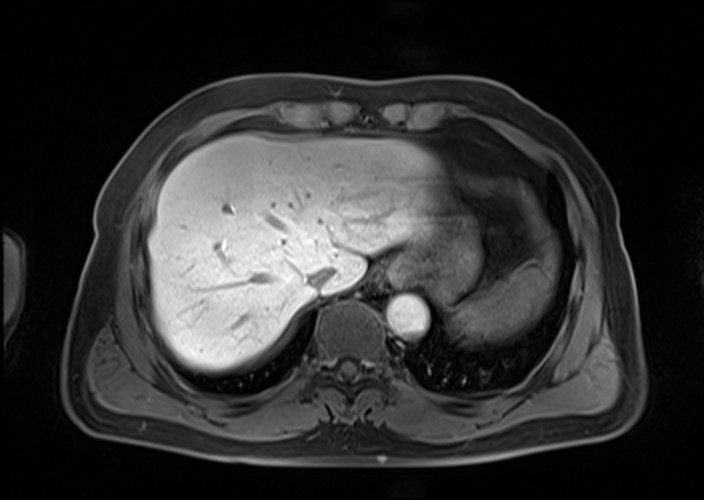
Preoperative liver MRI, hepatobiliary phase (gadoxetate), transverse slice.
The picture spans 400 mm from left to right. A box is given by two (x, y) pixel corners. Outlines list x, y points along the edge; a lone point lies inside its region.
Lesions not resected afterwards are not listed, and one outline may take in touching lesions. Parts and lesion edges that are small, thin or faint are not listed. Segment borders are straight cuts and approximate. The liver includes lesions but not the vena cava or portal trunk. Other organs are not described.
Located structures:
- Liver: outline (250, 132) (282, 142) (377, 140) (409, 146) (435, 166) (433, 213) (421, 231) (377, 253) (338, 245) (338, 254) (367, 260) (353, 285) (322, 295) (322, 284) (336, 268) (318, 267) (307, 276) (315, 297) (291, 316) (263, 353) (233, 369) (196, 369) (176, 355) (158, 327) (148, 238) (172, 170) (218, 138)
- Spleen: outline (528, 270) (545, 272) (549, 289) (527, 319) (487, 335) (464, 329) (474, 302) (499, 294)
No lesion that was later resected is cut by this slice.